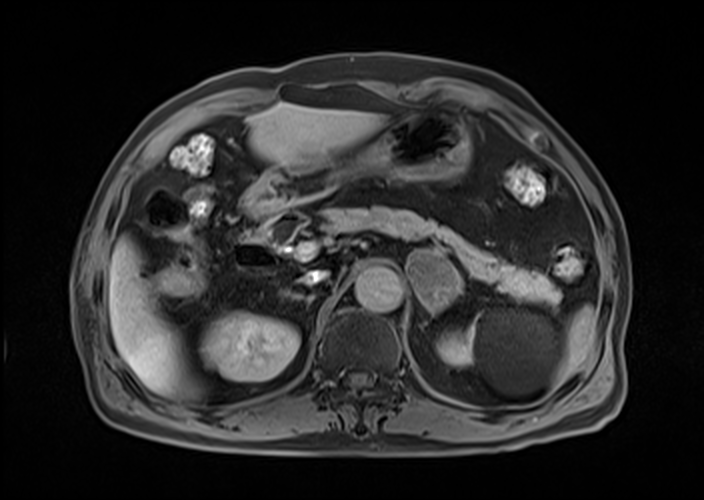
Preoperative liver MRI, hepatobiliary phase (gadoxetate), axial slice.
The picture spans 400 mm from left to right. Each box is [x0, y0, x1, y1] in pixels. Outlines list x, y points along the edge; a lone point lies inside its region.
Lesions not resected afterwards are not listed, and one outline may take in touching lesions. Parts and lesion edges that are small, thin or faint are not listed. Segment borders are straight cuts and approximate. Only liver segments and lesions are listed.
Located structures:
- S3: (291, 134)
- S5: (131, 316)
- S6: (156, 361)
This slice passes through no resected lesion.